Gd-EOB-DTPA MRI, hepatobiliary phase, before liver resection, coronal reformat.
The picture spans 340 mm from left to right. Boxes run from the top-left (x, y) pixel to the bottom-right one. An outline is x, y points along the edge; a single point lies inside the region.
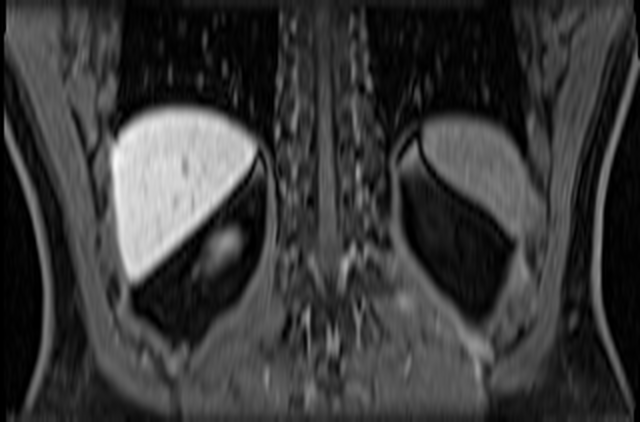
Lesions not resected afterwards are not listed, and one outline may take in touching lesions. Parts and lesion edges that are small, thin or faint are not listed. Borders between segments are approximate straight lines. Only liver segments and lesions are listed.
{"Couinaud segment VI": "outline 114,191 224,191 225,196 192,230 187,230 158,263 145,269 142,276 129,276 118,242", "Couinaud segment VII": "outline 145,112 216,112 219,119 236,125 239,132 250,138 253,150 247,169 226,191 114,190 114,146 126,126 142,119"}
No lesion that was later resected is cut by this slice.